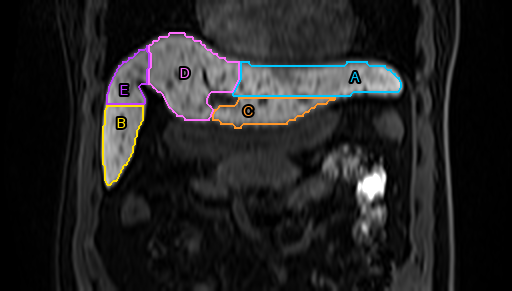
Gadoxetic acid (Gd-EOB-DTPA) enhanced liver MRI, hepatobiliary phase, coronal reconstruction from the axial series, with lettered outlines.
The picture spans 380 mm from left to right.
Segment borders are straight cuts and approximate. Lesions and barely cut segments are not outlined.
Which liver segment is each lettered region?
A: S2
B: S5
C: S3
D: S4
E: S8